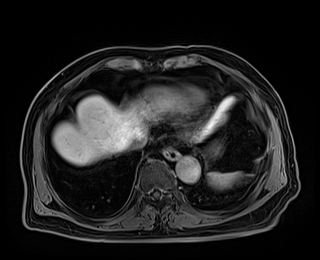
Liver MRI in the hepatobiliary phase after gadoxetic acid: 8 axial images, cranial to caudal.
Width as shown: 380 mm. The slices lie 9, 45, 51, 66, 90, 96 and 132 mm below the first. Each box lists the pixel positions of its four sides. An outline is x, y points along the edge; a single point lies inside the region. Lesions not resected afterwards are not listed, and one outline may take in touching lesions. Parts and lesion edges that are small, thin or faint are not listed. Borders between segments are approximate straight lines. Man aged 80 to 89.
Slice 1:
Shows segments 2, 4 and 8.
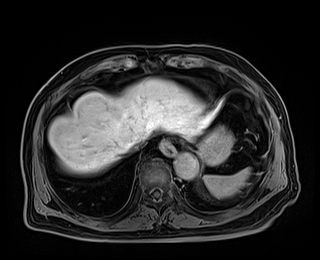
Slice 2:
Shows segments 2, 4, 7 and 8.
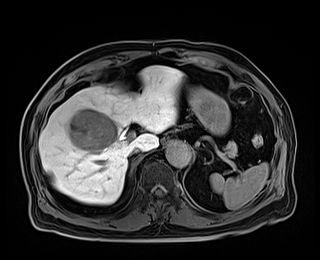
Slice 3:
Shows segments 1, 3, 4, 7 and 8. Liver lesion at left=68, top=109, right=118, bottom=153, in segment 8, 62 mm across on this slice, hypointense relative to the liver.
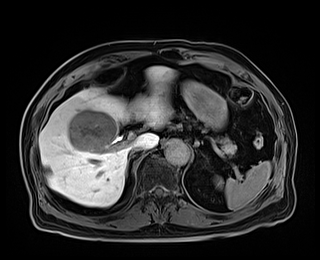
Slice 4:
Shows segments 1, 3, 4, 5 and 6. Liver lesion at left=68, top=109, right=116, bottom=153, lying in segment 5, measuring 60 mm on this slice, darker than the surrounding parenchyma.
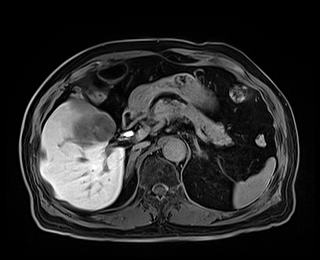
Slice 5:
Shows segments 5 and 6. Liver lesion at left=73, top=113, right=114, bottom=146, located in segment 5, longest diameter 52 mm here, hypointense to the surrounding liver.
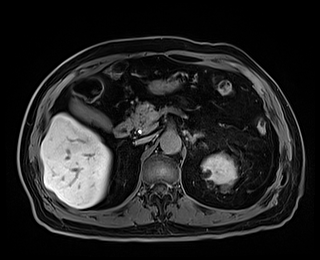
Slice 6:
Shows segments 5 and 6.
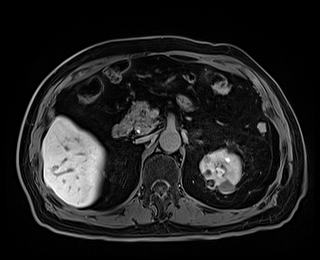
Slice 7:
Shows segments 5 and 6.
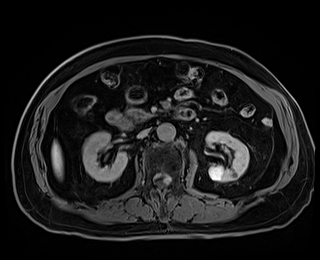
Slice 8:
Shows the liver.
Impression: liver lesion in segments 5 and 8, up to 62 mm across; later resected. Pathology after resection: hepatocellular carcinoma.